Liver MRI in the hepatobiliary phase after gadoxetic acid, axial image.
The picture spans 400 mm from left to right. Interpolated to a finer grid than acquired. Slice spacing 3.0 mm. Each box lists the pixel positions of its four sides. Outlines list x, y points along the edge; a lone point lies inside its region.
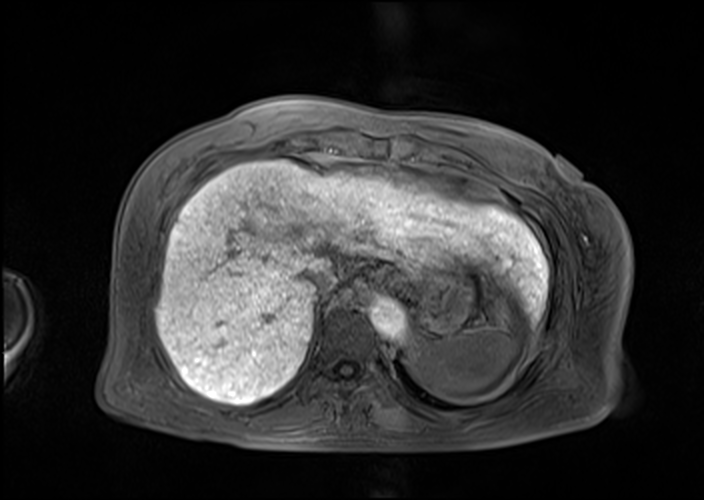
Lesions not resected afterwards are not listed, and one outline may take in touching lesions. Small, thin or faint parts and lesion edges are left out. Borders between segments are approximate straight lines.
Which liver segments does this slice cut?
Segments II, IV, VII and VIII.
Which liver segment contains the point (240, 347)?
Segment VII (right posterior section, superior).
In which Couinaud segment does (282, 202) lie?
Segment IV (left medial section).
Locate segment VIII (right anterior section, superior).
Outline (192, 196) (315, 262) (317, 275) (304, 273) (154, 311) (162, 297) (170, 232) (180, 210).
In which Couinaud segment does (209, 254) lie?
Segment VIII (right anterior section, superior).
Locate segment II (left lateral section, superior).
Outline (318, 176) (377, 180) (416, 196) (497, 204) (517, 214) (533, 230) (547, 264) (547, 293) (539, 317) (530, 315) (522, 292) (511, 279) (471, 257) (426, 263) (350, 255) (339, 247) (326, 247).